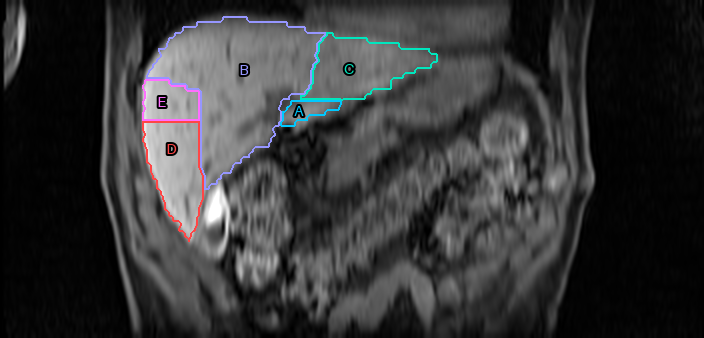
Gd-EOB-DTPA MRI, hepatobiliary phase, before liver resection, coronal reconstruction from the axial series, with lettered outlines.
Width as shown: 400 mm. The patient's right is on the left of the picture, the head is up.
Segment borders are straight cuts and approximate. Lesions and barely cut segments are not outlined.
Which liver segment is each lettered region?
A: segment 3
B: segment 4
C: segment 2
D: segment 5
E: segment 8